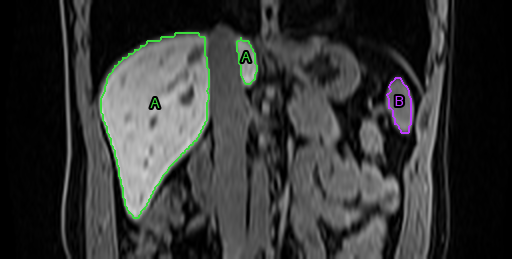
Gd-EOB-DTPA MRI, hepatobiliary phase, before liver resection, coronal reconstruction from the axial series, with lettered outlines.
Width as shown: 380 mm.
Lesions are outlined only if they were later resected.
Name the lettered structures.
A: liver
B: spleen